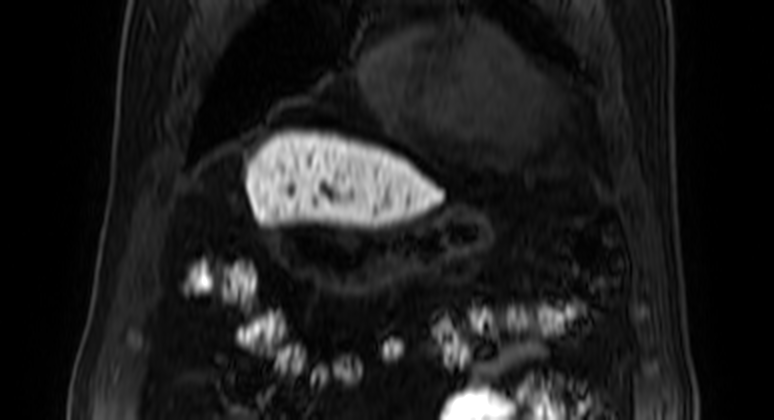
Liver MRI in the hepatobiliary phase after gadoxetic acid, coronal reconstruction from the axial series.
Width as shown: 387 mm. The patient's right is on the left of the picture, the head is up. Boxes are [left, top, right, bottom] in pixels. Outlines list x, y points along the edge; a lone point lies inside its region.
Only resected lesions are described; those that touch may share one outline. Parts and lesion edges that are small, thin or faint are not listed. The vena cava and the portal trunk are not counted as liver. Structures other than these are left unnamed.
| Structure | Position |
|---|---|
| liver | outline 277,128 285,132 291,128 318,128 321,132 342,132 345,136 374,140 385,152 410,164 423,182 443,198 433,199 422,211 413,211 382,227 353,227 360,222 358,219 277,219 274,223 263,223 252,214 246,161 250,149 |
No resected lesion lies on this slice.